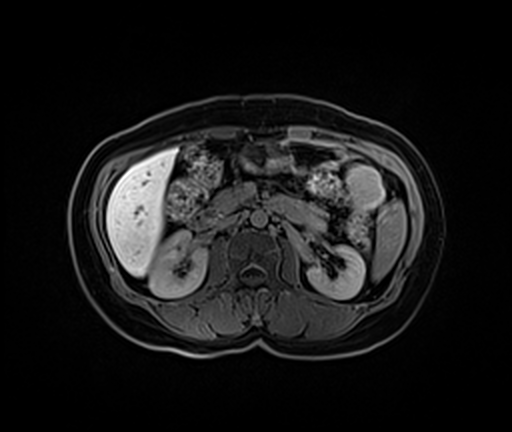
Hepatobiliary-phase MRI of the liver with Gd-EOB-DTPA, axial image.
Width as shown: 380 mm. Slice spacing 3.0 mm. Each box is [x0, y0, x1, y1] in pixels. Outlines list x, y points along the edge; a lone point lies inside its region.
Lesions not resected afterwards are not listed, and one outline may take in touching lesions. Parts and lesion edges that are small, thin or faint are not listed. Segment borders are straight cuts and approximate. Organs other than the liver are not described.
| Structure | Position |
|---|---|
| Couinaud segment V | outline 166,150 175,150 175,157 161,196 161,221 106,219 110,196 120,178 132,166 |
| Couinaud segment VI | outline 106,220 161,222 157,243 143,275 134,275 122,265 108,237 |